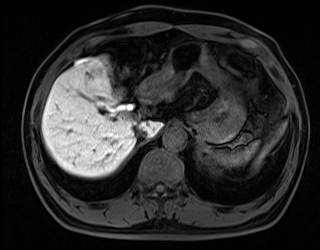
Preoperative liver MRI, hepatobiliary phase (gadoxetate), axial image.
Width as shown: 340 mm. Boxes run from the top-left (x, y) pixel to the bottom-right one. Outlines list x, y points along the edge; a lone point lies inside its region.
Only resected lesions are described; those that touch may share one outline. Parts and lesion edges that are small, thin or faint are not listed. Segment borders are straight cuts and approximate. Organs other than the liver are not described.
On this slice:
- Segment I (caudate lobe): outline 143,120 158,121 161,122 163,125 158,130 158,131 152,138 148,138 147,132 139,127 139,123
- Segment IV (left medial section): outline 109,53 112,54 113,56 113,58 109,64 109,67 105,69 91,68 86,70 82,66 84,63 89,61 91,59
- Segment VII (right posterior section, superior): outline 42,134 133,134 135,144 126,159 109,175 97,178 81,178 70,174 60,167 45,146
- Segment VIII (right anterior section, superior): outline 79,65 81,65 87,72 85,79 88,83 95,86 103,86 116,97 117,104 113,111 117,114 125,114 135,122 132,128 133,133 41,133 42,116 52,83 64,71
No lesion that was later resected is cut by this slice.